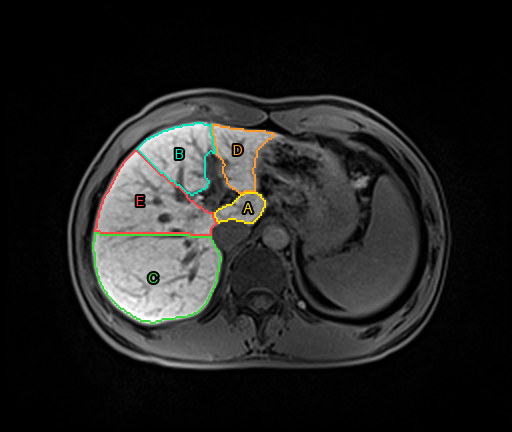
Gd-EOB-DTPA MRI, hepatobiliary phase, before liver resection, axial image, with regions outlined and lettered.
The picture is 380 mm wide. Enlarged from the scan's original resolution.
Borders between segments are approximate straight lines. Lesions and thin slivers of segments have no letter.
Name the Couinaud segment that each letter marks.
A: segment I
B: segment IV
C: segment VII
D: segment III
E: segment VIII